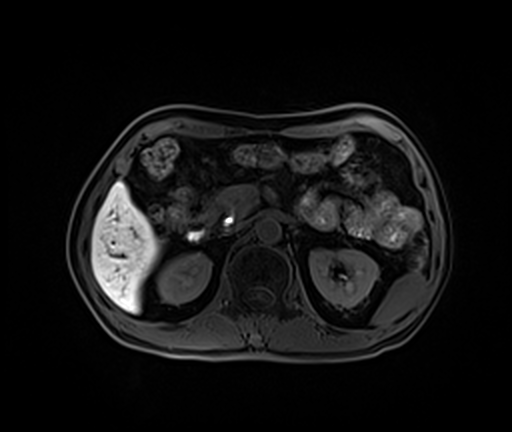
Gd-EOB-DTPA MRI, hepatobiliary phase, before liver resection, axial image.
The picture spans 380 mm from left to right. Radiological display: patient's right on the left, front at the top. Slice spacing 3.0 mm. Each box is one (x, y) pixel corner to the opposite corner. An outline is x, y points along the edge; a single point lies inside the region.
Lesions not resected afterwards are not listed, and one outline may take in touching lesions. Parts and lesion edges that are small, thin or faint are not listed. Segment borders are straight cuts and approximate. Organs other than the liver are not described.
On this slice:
- Couinaud segment V: outline 116,182 121,182 125,186 129,201 147,220 155,245 92,245 96,216
- Couinaud segment VI: outline 92,246 155,246 155,257 137,290 139,307 135,313 120,307 98,283 92,267
No resected lesion lies on this slice.